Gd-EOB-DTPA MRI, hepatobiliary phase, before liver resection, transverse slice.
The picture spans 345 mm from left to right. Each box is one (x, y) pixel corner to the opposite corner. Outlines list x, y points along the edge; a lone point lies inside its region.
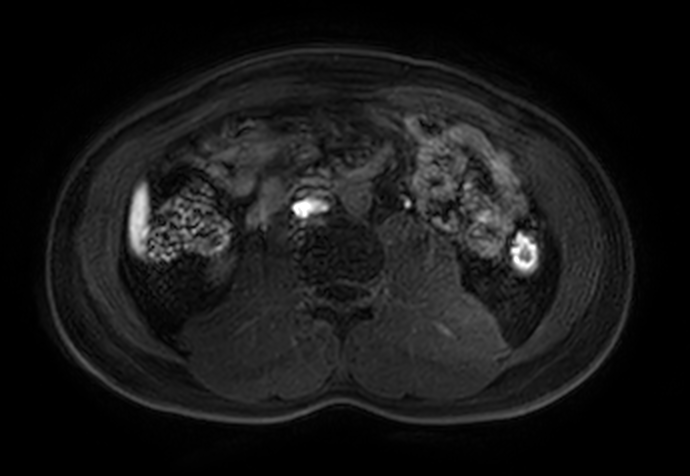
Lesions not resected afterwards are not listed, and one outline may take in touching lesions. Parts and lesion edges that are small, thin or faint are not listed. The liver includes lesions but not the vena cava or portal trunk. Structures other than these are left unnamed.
The liver occupies outline 140,188 145,190 145,195 147,196 147,211 145,212 145,221 143,222 145,233 136,245 132,239 132,232 130,231 130,214 132,213 134,196. The right paraspinal muscle group (erector spinae) occupies outline 288,302 297,306 295,323 323,334 331,346 335,363 329,377 313,393 297,399 282,399 272,393 265,401 238,401 206,389 190,367 192,354 245,332. The left paraspinal muscle group (erector spinae) occupies outline 392,308 407,314 434,336 487,354 495,364 489,385 467,397 449,399 426,399 411,391 404,391 401,397 384,397 362,385 346,367 346,352 356,334 381,324.